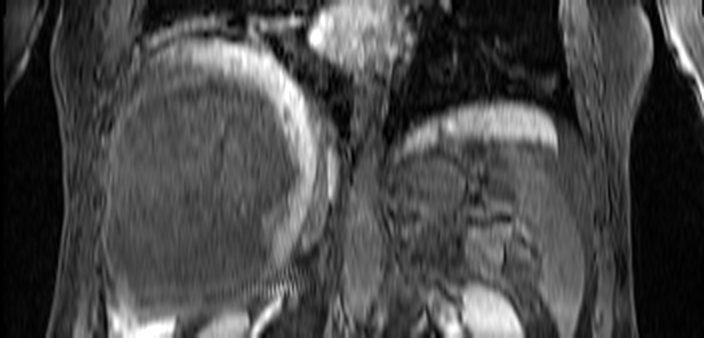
Preoperative liver MRI, hepatobiliary phase (gadoxetate), coronal reconstruction from the axial series.
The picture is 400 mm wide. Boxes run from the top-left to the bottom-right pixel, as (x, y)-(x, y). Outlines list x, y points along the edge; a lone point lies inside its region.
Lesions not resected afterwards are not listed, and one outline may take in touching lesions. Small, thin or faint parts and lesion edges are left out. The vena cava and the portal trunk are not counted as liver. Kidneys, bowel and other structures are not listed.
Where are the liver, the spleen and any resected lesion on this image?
The liver occupies (102, 37)-(319, 337) and (404, 100)-(559, 157). Spleen: outline (511, 148) (524, 148) (529, 157) (535, 159) (537, 167) (553, 180) (581, 244) (583, 299) (579, 302) (571, 337) (560, 337) (560, 328) (556, 326) (558, 318) (552, 315) (542, 294) (542, 254) (538, 252) (528, 217) (506, 167). The lesion is seen at (104, 63)-(297, 337), 172 mm across on this slice, hypointense relative to the liver.